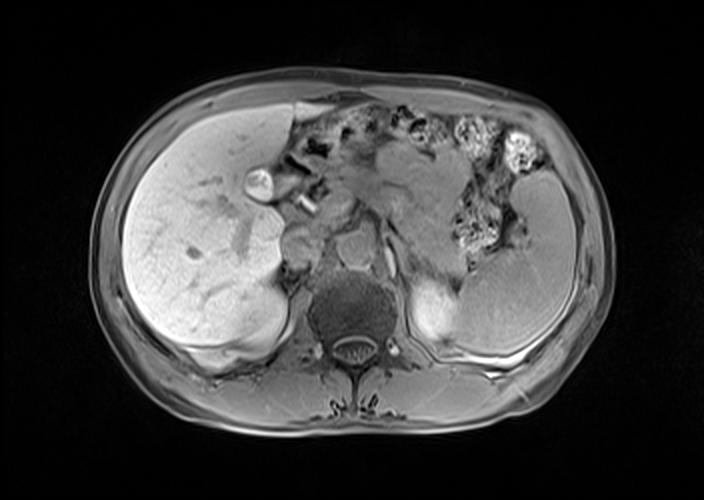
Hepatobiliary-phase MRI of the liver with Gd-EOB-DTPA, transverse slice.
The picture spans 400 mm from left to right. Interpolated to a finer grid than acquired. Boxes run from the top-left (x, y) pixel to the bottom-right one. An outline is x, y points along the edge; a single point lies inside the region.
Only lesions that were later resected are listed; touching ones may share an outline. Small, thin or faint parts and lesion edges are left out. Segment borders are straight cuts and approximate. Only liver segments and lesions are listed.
{"S3": "(292, 102) to (333, 119)", "S4": "outline 280,102 291,106 287,141 277,153 247,169 190,131 198,120 211,118 214,114 264,104 279,106", "S5": "outline 186,130 243,168 239,174 239,193 256,206 277,210 283,218 279,241 126,281 122,236 128,204 152,164", "S6": "outline 274,242 279,242 281,263 271,274 271,293 263,323 255,331 221,345 182,345 168,339 138,309 126,283"}
No resected lesion lies on this slice.